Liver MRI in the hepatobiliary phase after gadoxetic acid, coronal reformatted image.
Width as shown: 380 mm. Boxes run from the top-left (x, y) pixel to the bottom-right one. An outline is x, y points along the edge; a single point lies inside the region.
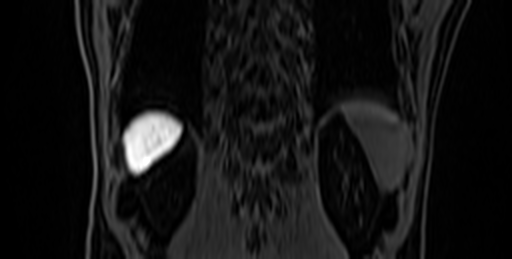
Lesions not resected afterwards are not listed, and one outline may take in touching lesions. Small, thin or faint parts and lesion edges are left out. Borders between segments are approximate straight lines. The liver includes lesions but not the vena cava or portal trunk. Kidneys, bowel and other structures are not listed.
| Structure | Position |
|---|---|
| liver | (124, 113) to (179, 173) |
| spleen | (344, 105) to (407, 193) |
No lesion that was later resected is cut by this slice.